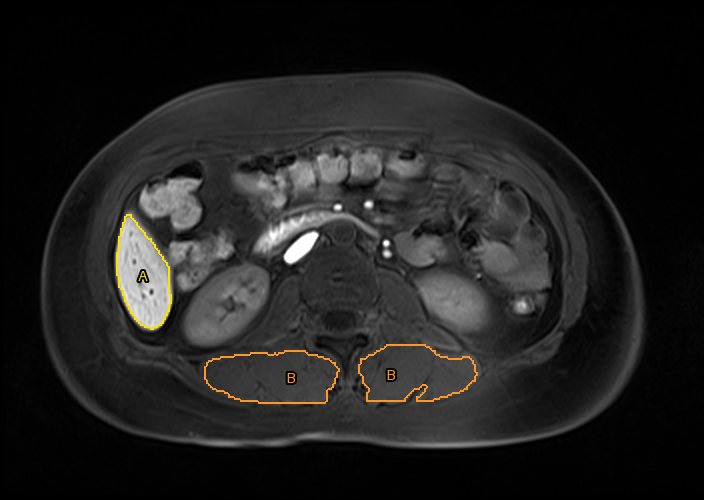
Gd-EOB-DTPA MRI, hepatobiliary phase, before liver resection, axial slice, with lettered outlines.
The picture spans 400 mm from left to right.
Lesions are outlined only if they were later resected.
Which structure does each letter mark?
A: liver
B: paraspinal muscle group (erector spinae)